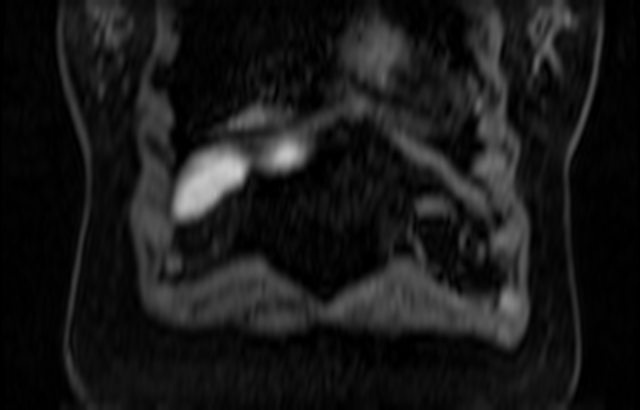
Liver MRI in the hepatobiliary phase after gadoxetic acid, coronal reconstruction from the axial series.
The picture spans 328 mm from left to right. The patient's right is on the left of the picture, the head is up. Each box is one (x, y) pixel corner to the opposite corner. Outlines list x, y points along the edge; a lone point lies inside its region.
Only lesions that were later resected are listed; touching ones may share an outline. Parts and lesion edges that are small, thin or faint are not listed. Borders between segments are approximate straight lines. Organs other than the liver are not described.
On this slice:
- Couinaud segment III: (268, 157) to (319, 170)
- Couinaud segment IV: outline 285,130 287,142 274,163 245,163 243,169 249,176 240,190 225,190 202,218 176,217 176,192 182,189 180,179 197,144 216,144 220,137 223,148 236,150 239,157 272,157
No resected lesion lies on this slice.